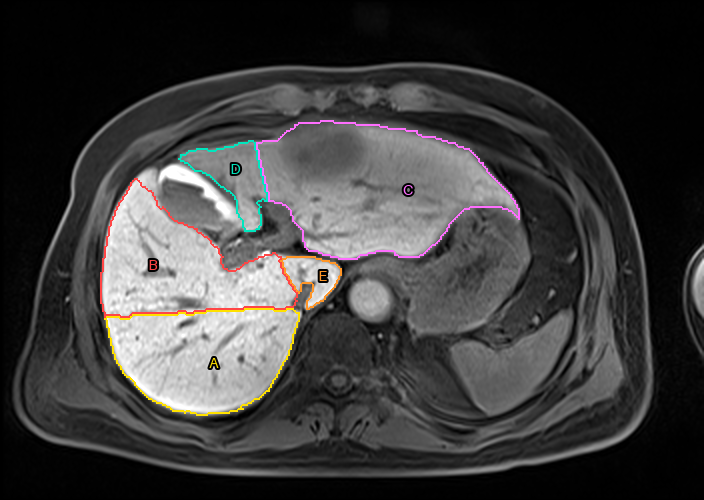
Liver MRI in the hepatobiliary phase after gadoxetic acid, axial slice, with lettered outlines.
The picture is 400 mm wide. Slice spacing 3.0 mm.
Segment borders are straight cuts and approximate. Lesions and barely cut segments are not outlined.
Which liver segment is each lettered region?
A: segment VII
B: segment VIII
C: segment II
D: segment IV
E: segment I